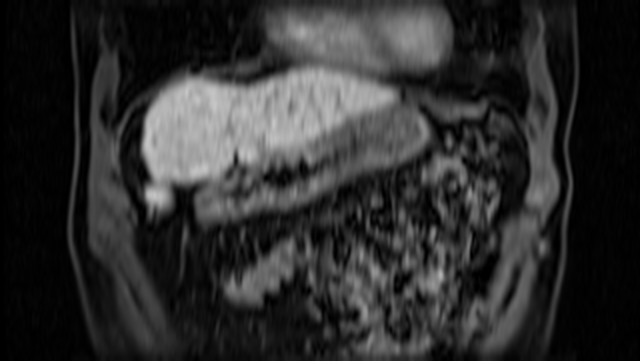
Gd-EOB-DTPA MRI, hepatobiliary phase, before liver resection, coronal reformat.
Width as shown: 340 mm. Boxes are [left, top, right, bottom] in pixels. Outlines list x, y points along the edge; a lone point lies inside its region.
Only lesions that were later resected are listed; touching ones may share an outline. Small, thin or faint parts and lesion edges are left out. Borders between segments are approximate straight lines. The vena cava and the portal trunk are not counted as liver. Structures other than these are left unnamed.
The liver is seen at outline 309,62 362,73 377,85 388,85 395,100 376,112 345,117 306,146 275,151 260,163 241,163 235,151 229,167 207,179 170,179 168,174 152,173 142,150 144,119 161,90 178,85 181,79 260,85 263,79 282,79 291,68 306,68.
This slice passes through no resected lesion.